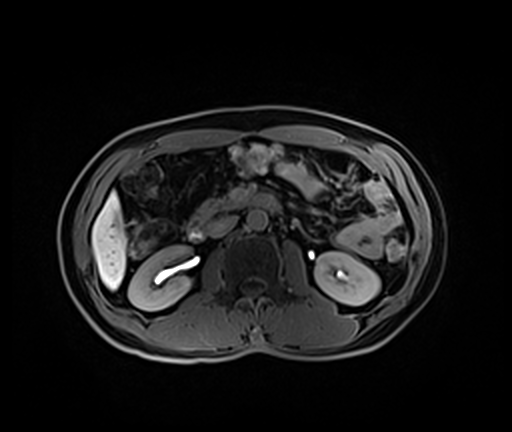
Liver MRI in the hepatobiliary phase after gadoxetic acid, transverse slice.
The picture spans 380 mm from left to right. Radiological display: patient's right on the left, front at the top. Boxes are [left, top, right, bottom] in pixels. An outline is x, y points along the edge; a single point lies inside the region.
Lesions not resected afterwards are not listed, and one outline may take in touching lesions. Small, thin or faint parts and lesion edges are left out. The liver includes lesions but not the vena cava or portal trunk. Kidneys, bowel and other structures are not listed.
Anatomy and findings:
- Liver: outline 112,192 119,202 119,213 125,232 125,267 121,281 115,289 104,283 92,243 94,224
- Right paraspinal muscle group: outline 202,306 221,306 226,312 245,312 249,318 249,327 241,334 241,341 227,347 174,347 162,345 148,335 148,326 152,322 163,322 170,316 185,314
- Left paraspinal muscle group: outline 298,302 309,304 312,310 328,318 347,316 355,322 355,335 349,343 341,345 302,347 276,341 260,323 262,312 266,308 283,312 288,306
No lesion that was later resected is cut by this slice.